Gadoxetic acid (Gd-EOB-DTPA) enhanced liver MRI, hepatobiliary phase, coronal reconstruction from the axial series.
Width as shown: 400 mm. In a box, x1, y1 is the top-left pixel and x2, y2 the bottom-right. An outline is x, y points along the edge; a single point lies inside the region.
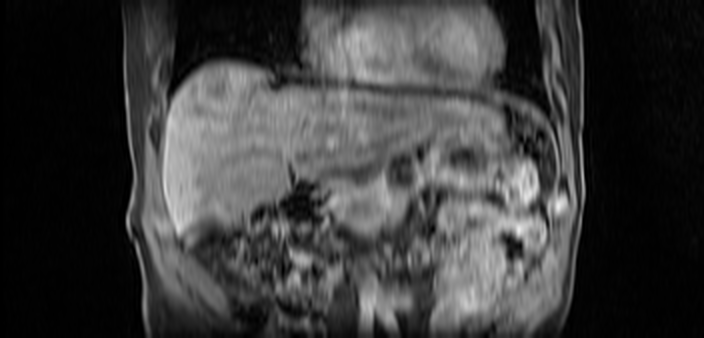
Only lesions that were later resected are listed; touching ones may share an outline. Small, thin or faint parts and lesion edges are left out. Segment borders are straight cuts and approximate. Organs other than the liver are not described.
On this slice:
- Segment II: outline 331,90 352,90 355,95 426,95 429,100 460,100 467,109 462,115 445,115 426,136 320,136 324,120 322,95 328,95
- Segment III: outline 319,137 418,137 419,141 408,142 406,147 395,147 392,152 379,152 377,157 369,157 366,163 337,163 334,168 315,168 312,173 305,173 302,165 310,157 310,149 316,146
- Segment IV: outline 217,58 254,69 273,95 321,95 321,130 309,152 289,159 285,194 228,226 202,216 204,226 177,237 172,207 198,167 202,80
- Segment V: outline 165,153 195,153 197,159 197,167 189,188 171,210 164,188
- Segment VIII: outline 193,74 203,74 201,109 207,120 203,122 197,141 191,143 195,152 166,152 168,117 176,96 192,83
- Liver lesion: outline 213,69 230,69 239,75 243,85 255,85 251,98 257,104 252,110 213,110 210,115 205,115 202,110 192,109 196,104 194,96 198,85 206,83 204,75; in segment IV; measuring 38 mm on this slice